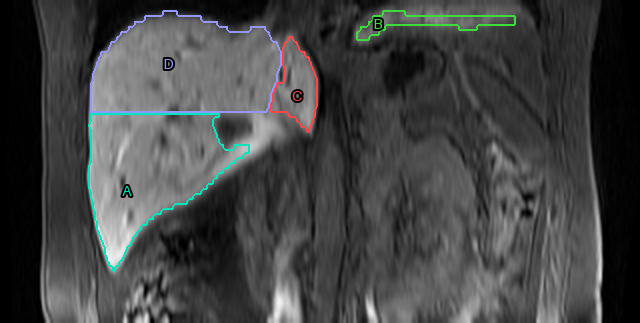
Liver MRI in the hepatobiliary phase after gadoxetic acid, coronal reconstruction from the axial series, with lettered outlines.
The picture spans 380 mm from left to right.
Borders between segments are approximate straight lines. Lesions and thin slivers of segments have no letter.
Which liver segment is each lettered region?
A: segment V (right anterior section, inferior)
B: segment II (left lateral section, superior)
C: segment I (caudate lobe)
D: segment VIII (right anterior section, superior)